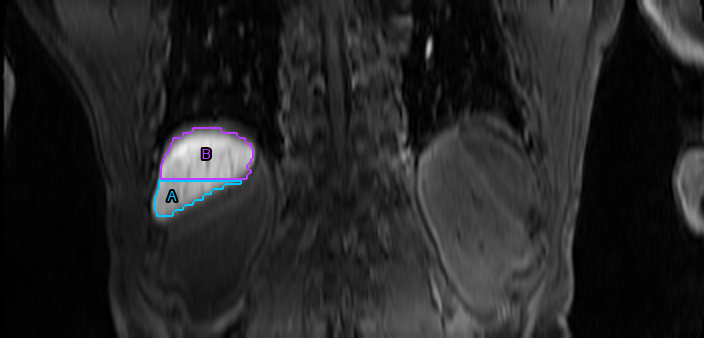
Liver MRI in the hepatobiliary phase after gadoxetic acid, coronal reformatted image, with lettered outlines.
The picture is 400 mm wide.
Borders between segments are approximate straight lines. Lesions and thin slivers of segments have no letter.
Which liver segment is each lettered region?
A: segment VI
B: segment VII